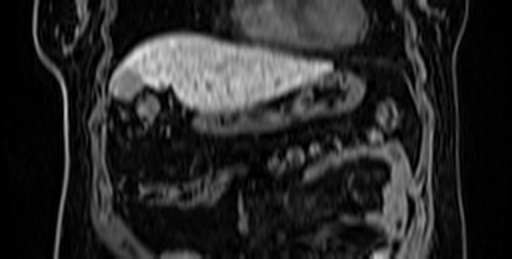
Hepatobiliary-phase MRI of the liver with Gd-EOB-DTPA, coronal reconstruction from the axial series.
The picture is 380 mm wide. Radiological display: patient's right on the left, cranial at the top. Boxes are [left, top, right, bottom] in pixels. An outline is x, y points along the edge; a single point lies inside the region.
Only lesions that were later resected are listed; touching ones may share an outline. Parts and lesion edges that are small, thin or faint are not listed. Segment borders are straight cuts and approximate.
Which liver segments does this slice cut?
Segments II, III and IV.
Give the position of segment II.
[188, 36, 331, 80].
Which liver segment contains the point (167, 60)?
Segment IV.